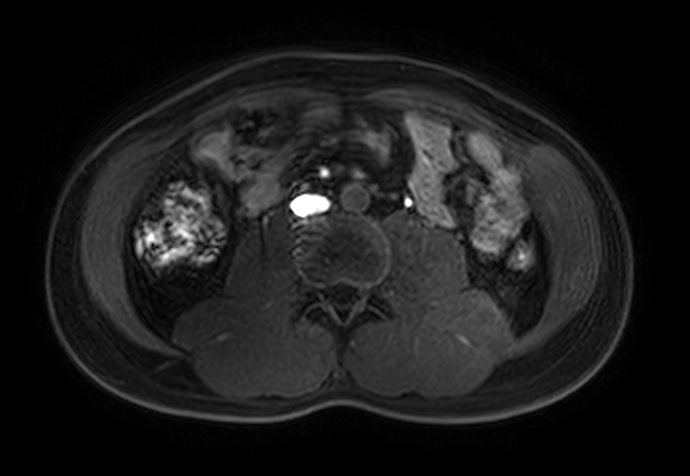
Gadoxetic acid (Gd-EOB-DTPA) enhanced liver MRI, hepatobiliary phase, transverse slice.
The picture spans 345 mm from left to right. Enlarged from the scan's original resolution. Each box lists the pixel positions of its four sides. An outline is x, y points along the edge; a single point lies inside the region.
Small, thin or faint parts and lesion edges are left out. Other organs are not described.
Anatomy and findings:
- Right paraspinal muscle group: left=194, top=312, right=331, bottom=399
- Left paraspinal muscle group: left=348, top=312, right=491, bottom=397